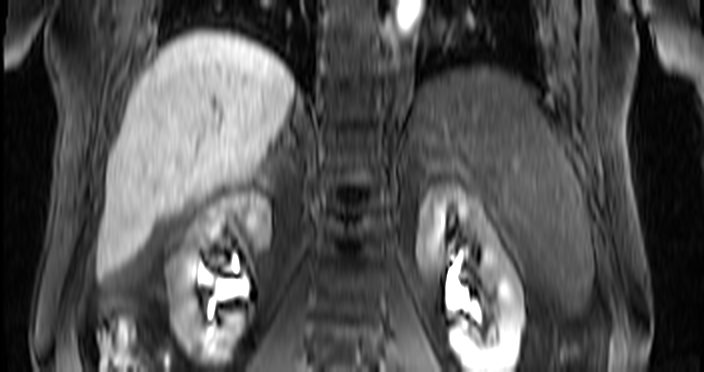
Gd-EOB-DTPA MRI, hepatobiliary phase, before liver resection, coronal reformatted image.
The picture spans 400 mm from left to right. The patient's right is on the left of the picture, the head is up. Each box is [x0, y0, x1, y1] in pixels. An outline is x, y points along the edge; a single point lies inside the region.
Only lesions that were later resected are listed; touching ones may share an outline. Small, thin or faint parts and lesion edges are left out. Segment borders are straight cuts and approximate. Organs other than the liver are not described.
Couinaud segment VI: outline 126,110 287,114 279,138 267,146 256,168 240,179 219,179 192,202 159,214 153,236 135,260 97,278 96,239 106,207 110,146. Couinaud segment VII lies at [126, 29, 295, 110].
No resected lesion lies on this slice.